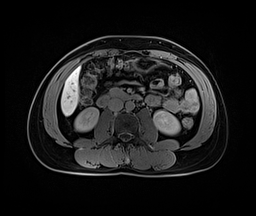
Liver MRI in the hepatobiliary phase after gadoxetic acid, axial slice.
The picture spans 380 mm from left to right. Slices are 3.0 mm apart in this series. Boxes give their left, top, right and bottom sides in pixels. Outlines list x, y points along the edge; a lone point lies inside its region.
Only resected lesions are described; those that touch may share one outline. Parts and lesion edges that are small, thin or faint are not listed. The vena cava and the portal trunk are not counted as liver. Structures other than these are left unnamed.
The liver lies at outline (77, 68) (79, 68) (77, 77) (77, 102) (73, 111) (70, 114) (66, 115) (63, 112) (61, 106) (63, 89) (66, 80). The right paraspinal muscle group (erector spinae) lies at outline (107, 145) (110, 145) (111, 149) (121, 149) (120, 158) (122, 160) (122, 162) (119, 163) (117, 166) (108, 166) (101, 163) (97, 164) (94, 167) (86, 167) (76, 160) (75, 152) (78, 149) (103, 149). Left paraspinal muscle group (erector spinae): outline (141, 147) (147, 151) (172, 151) (175, 155) (175, 159) (171, 164) (164, 167) (154, 167) (151, 165) (146, 168) (137, 168) (134, 166) (134, 164) (129, 157) (129, 152) (132, 148) (139, 150).